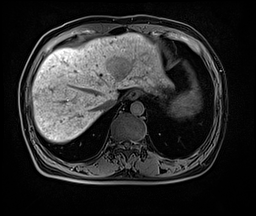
Hepatobiliary-phase MRI of the liver with Gd-EOB-DTPA, axial image.
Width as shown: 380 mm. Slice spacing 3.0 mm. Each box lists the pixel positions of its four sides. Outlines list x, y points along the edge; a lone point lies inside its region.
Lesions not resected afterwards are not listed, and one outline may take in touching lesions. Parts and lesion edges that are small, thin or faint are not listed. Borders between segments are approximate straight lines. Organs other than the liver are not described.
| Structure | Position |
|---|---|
| segment I | (113, 95) |
| segment II | (131, 60) |
| segment IV | (85, 66) |
| segment VII | (61, 129) |
| segment VIII | (53, 97) |
| liver lesion | left=106, top=57, right=131, bottom=80; in segment II; 40 mm across on this slice; hypointense relative to the liver |